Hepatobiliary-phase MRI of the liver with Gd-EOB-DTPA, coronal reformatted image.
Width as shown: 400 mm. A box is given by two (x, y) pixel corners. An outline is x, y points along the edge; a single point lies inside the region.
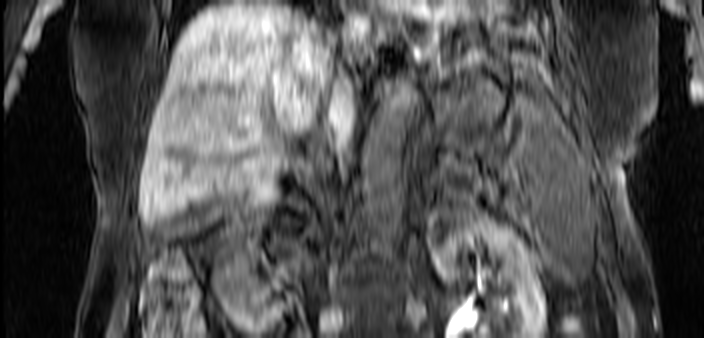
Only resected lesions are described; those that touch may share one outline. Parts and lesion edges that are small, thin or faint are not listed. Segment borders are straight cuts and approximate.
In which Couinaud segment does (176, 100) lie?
Segment VIII (right anterior section, superior).
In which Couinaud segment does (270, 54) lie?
Segment VII (right posterior section, superior).
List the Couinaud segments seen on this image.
Segments I, V, VI, VII and VIII.